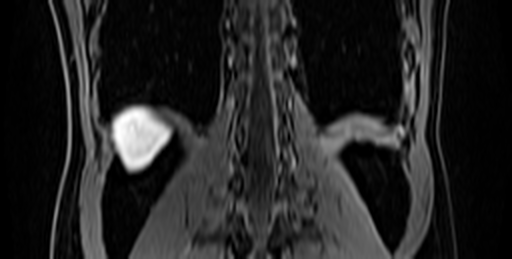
Liver MRI in the hepatobiliary phase after gadoxetic acid, coronal reconstruction from the axial series.
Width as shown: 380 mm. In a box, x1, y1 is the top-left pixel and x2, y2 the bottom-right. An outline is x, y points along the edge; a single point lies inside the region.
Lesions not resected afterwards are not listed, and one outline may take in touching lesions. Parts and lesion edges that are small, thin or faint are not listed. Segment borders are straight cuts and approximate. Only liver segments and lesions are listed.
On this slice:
- Couinaud segment VI: (138, 137)
No lesion that was later resected is cut by this slice.